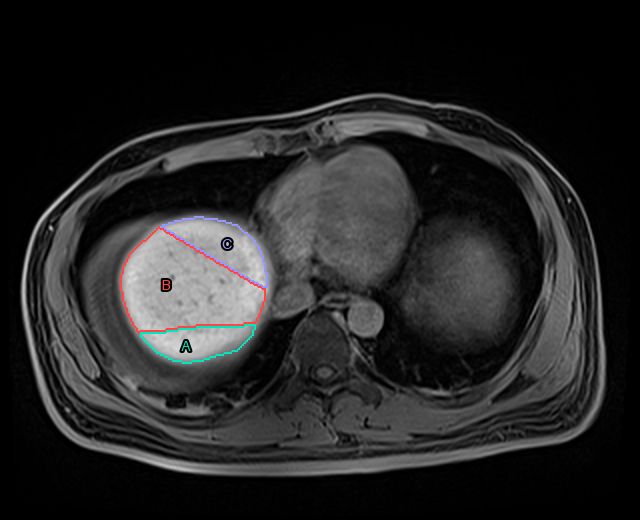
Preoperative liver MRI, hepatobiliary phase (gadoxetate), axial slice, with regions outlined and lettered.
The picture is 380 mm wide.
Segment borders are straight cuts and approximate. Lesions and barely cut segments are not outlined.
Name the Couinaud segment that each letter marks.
A: segment 7
B: segment 8
C: segment 4